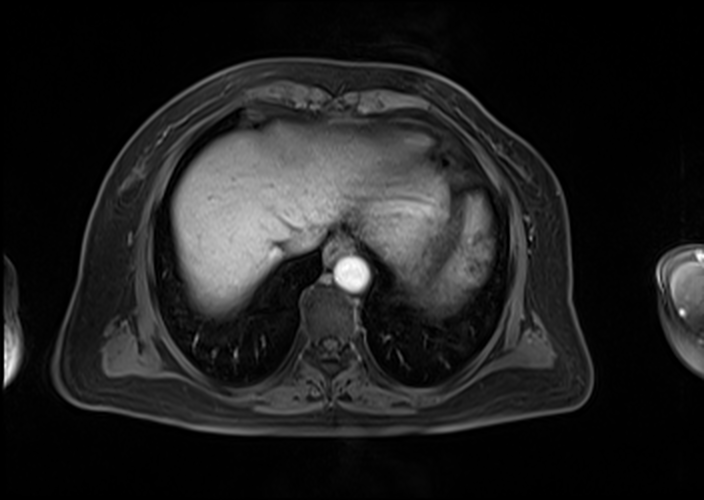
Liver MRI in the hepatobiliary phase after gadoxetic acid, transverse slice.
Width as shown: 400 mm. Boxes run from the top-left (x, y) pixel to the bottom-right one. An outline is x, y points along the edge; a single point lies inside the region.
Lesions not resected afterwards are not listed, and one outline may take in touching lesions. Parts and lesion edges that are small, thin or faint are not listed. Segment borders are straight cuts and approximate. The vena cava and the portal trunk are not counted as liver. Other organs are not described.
Findings:
- Liver: outline 276,130 285,132 302,146 333,144 343,148 343,165 321,211 315,217 306,217 303,225 287,226 289,237 277,242 281,257 275,260 267,275 231,309 204,311 192,297 190,280 178,261 174,227 176,190 182,176 214,144 236,134 261,138